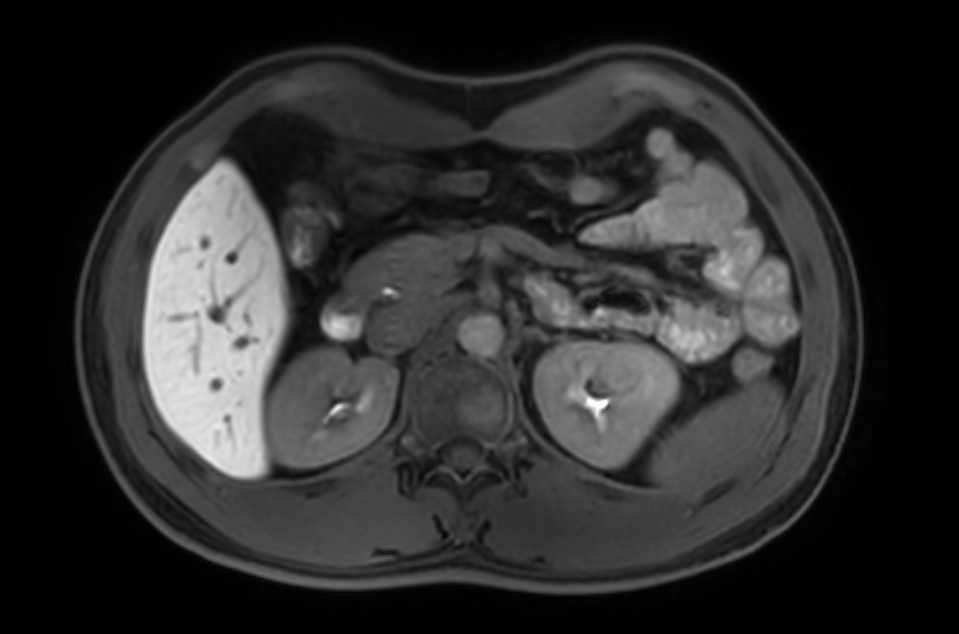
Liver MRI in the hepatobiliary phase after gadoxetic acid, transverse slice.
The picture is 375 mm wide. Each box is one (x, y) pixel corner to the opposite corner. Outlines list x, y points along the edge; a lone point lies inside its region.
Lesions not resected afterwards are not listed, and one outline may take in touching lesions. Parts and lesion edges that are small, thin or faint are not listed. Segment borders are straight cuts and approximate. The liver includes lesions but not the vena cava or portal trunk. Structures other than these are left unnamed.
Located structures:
- Liver: outline 219,162 232,164 241,173 262,207 278,248 287,306 259,404 266,467 259,476 248,478 212,465 164,421 144,364 146,290 157,244 189,189
- Spleen: outline 754,386 776,386 783,392 783,405 748,465 710,485 656,485 649,476 649,454 667,427 687,424 690,415
- Right back muscle group (paraspinal): outline 386,470 394,472 402,500 420,488 438,488 456,507 447,529 435,536 435,547 410,561 385,549 364,558 308,554 256,531 237,513 242,500 263,495 314,500
- Left back muscle group (paraspinal): outline 535,468 561,472 605,500 682,509 689,522 659,545 607,561 498,556 482,545 489,532 475,522 473,495 480,488 508,488 516,498 524,498 528,475
This slice passes through no resected lesion.